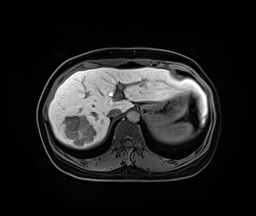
Gd-EOB-DTPA MRI, hepatobiliary phase, before liver resection, transverse slice.
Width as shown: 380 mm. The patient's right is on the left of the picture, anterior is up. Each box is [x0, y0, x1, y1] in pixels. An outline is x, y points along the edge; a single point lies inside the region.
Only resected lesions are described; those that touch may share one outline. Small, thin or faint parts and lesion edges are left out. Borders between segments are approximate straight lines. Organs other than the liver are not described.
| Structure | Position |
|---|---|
| segment I (caudate lobe) | [112, 99, 132, 111] |
| segment III (left lateral section, inferior) | outline 145,67 166,70 178,81 192,80 204,95 205,113 202,114 200,96 193,90 161,100 133,101 128,99 125,94 127,85 119,81 118,69 |
| segment IV (left medial section) | outline 97,68 117,69 118,81 116,83 112,92 108,95 112,101 112,108 110,107 87,70 |
| segment VII (right posterior section, superior) | [49, 110, 109, 148] |
| segment VIII (right anterior section, superior) | outline 79,71 87,71 111,109 107,113 49,109 50,104 54,98 57,89 70,76 |
| hepatic lesion | [63, 115, 96, 146]; lying in segment VII; measuring 55 mm on this slice; hypointense to the surrounding liver |